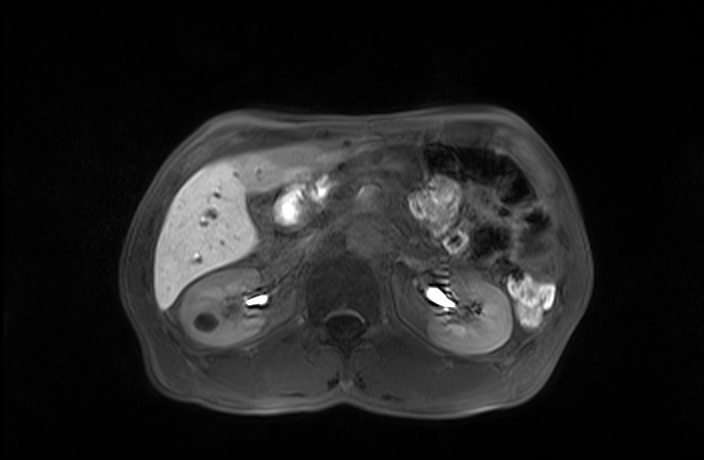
Hepatobiliary-phase MRI of the liver with Gd-EOB-DTPA, transverse slice.
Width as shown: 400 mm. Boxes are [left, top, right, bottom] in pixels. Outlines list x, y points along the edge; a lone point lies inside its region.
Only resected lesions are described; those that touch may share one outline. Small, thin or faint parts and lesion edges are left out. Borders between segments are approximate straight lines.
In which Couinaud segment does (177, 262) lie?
Segment VI (right posterior section, inferior).
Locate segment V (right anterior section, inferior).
Outline 214,162 227,162 245,194 245,211 257,230 257,243 249,251 198,243 171,233 160,235 166,212 180,188 196,170.
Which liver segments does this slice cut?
Segments III, IV, V and VI.